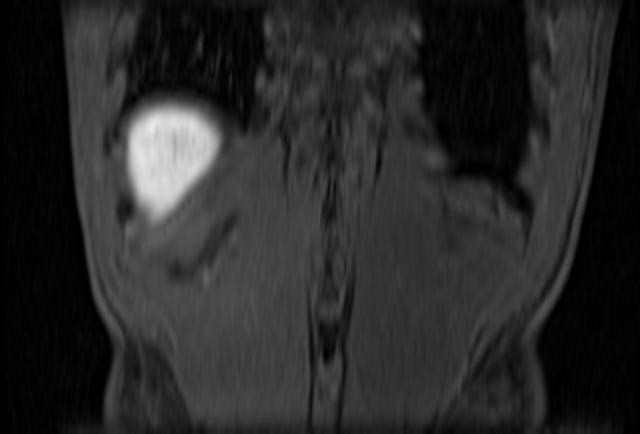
Preoperative liver MRI, hepatobiliary phase (gadoxetate), coronal reformatted image.
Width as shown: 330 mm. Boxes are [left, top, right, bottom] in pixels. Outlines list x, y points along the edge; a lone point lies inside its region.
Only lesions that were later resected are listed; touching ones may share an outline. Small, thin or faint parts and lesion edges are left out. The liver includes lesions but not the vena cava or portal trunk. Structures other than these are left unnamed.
The liver lies at [126, 102, 225, 223].
No resected lesion lies on this slice.